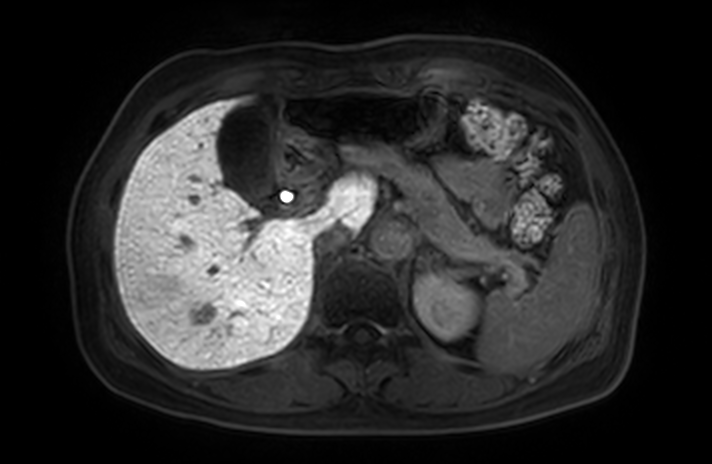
Gd-EOB-DTPA MRI, hepatobiliary phase, before liver resection, axial image.
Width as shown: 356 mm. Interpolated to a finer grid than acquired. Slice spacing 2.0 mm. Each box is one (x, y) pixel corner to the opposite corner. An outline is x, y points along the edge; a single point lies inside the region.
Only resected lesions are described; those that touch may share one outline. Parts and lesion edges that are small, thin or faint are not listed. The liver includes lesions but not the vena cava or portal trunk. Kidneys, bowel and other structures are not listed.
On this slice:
- Liver: outline 218,102 231,102 215,132 221,183 253,210 247,222 250,230 272,220 311,218 326,203 330,188 350,176 371,180 375,195 373,209 359,229 334,223 313,236 307,313 281,349 229,367 200,369 162,355 132,323 118,283 114,236 120,202 140,154 174,124
- Spleen: outline 574,206 589,206 591,221 595,222 595,281 583,321 555,351 531,365 500,369 484,363 478,353 484,306 500,296 525,294 542,281 550,258 554,257 560,224
- Hepatic lesion: (188, 302) to (217, 325); longest diameter 15 mm here; hypointense relative to the liver